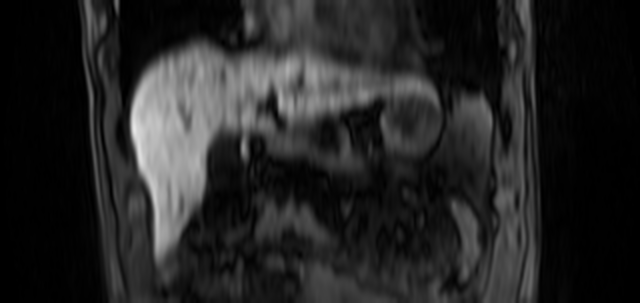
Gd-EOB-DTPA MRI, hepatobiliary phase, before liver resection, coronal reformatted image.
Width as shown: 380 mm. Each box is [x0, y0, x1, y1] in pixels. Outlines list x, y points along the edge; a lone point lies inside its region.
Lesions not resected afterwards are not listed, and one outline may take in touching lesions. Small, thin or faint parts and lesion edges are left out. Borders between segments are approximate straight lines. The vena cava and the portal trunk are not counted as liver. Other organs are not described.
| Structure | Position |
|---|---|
| liver | outline 189,40 206,40 231,61 256,59 240,51 331,56 343,66 371,66 385,76 418,76 435,89 375,95 310,120 287,120 278,109 278,92 271,90 257,102 259,114 269,117 270,130 213,132 199,200 189,208 179,236 157,257 152,193 132,140 132,102 148,66 |